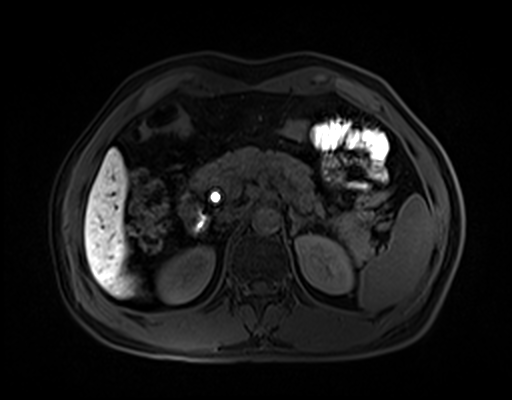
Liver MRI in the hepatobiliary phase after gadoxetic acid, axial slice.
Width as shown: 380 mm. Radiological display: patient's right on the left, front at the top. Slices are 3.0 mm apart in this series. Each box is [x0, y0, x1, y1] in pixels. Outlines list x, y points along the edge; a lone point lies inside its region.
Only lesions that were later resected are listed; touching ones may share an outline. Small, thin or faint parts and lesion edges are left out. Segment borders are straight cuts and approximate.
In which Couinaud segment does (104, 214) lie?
Segment V (right anterior section, inferior).
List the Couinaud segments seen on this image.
Segments V and VI.
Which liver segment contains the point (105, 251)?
Segment VI (right posterior section, inferior).